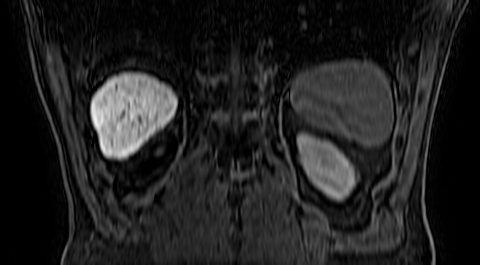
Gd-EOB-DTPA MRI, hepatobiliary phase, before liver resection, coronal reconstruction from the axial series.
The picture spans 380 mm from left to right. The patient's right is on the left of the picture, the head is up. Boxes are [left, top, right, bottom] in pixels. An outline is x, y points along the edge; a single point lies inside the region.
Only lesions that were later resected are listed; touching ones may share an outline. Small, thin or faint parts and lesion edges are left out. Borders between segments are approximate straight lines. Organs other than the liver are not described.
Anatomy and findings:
- Couinaud segment VI: [91, 96, 176, 158]
- Couinaud segment VII: [96, 73, 172, 95]
No resected lesion lies on this slice.